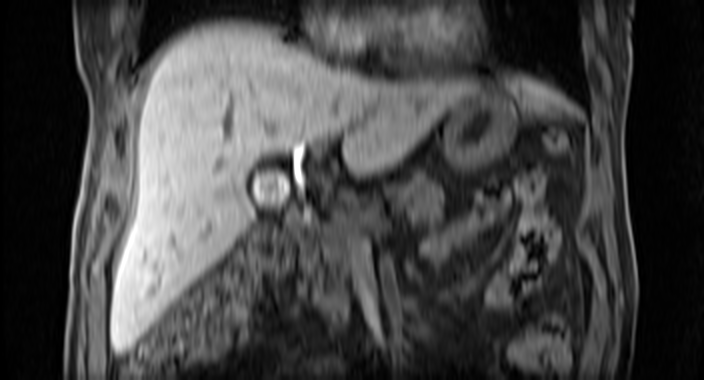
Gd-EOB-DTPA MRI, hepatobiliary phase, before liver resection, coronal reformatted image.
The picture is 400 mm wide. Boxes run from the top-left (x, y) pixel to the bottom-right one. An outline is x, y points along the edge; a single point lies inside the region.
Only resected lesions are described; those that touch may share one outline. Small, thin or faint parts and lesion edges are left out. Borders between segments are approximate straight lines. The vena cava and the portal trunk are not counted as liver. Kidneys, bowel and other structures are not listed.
Liver: outline 203,21 248,21 272,32 285,48 306,53 349,79 374,79 376,84 470,79 475,88 446,105 408,152 376,173 352,172 344,136 321,136 288,152 263,152 245,175 253,220 145,331 126,347 115,347 112,296 138,209 138,138 146,96 166,48.
This slice passes through no resected lesion.